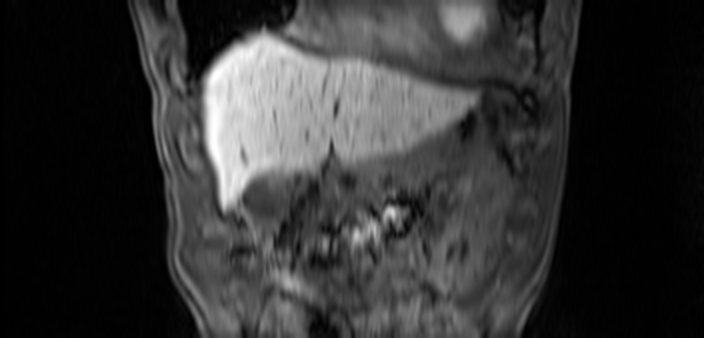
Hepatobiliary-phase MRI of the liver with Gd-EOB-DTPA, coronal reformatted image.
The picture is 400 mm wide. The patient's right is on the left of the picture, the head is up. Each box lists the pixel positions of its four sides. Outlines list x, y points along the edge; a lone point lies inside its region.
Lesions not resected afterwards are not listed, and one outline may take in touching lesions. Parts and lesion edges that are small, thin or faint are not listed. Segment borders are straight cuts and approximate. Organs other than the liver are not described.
Segment II occupies outline (348, 58) (366, 58) (369, 63) (398, 63) (401, 69) (420, 69) (419, 77) (430, 79) (433, 85) (476, 90) (479, 98) (465, 112) (463, 120) (334, 120) (350, 72). Segment III occupies outline (334, 121) (450, 121) (451, 125) (445, 128) (448, 136) (427, 136) (417, 151) (409, 152) (407, 157) (381, 157) (378, 163) (363, 163) (360, 168) (341, 168) (334, 157). Segment IV lies at outline (280, 37) (311, 53) (347, 58) (329, 157) (320, 173) (250, 179) (238, 194) (230, 183) (236, 178) (236, 149) (218, 128) (238, 109) (230, 96) (264, 72) (264, 54) (276, 51). Segment V: outline (231, 147) (235, 149) (237, 162) (235, 165) (235, 178) (230, 179) (229, 183) (237, 191) (237, 194) (241, 195) (241, 199) (235, 200) (228, 210) (221, 210) (220, 191) (214, 183) (216, 175) (212, 172) (212, 165) (206, 148). Segment VIII occupies outline (247, 32) (274, 32) (279, 40) (273, 43) (274, 52) (263, 54) (263, 72) (229, 96) (237, 109) (229, 112) (225, 125) (217, 130) (231, 146) (203, 147) (198, 114) (200, 80) (212, 59) (231, 42) (240, 42).